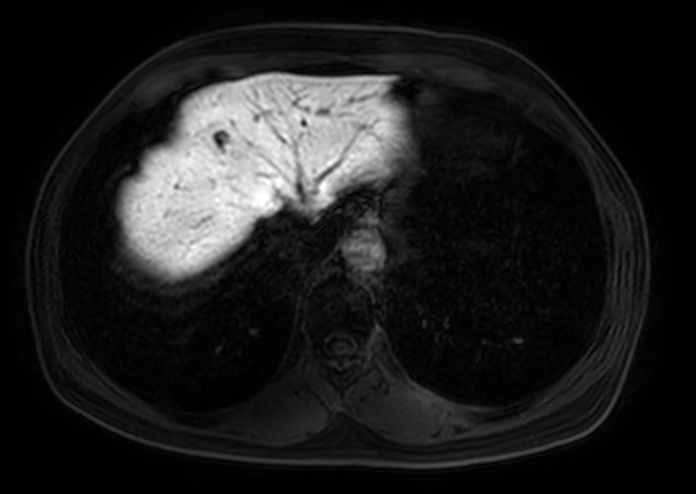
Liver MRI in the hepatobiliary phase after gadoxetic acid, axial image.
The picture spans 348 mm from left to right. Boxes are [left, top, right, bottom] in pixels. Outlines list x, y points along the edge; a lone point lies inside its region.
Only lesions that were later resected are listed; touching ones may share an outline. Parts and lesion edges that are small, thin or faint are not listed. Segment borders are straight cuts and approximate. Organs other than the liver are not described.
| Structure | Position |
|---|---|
| segment 2 | outline 274,74 307,74 316,78 395,76 397,79 387,95 405,108 411,124 411,151 405,167 387,181 344,183 333,194 331,203 317,211 298,207 289,193 278,205 232,83 |
| segment 4 | outline 226,82 233,84 237,94 277,200 275,209 182,109 190,96 |
| segment 7 | outline 238,240 243,241 231,253 191,273 162,275 144,267 144,264 |
| segment 8 | outline 180,108 273,209 259,214 245,239 142,265 124,241 118,204 124,188 142,175 150,152 176,137 |